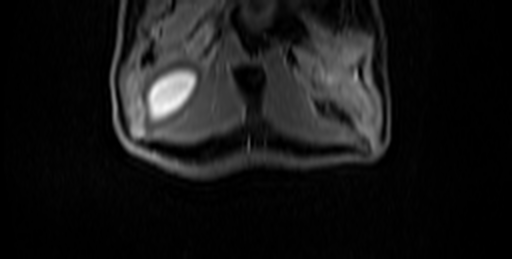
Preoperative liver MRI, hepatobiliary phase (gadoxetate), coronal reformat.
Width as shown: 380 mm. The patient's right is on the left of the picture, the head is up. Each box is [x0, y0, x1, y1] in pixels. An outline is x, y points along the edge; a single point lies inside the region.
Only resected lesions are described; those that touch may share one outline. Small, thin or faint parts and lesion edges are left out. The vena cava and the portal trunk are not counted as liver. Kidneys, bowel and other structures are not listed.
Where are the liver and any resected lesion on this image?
The liver occupies [146, 69, 199, 120].